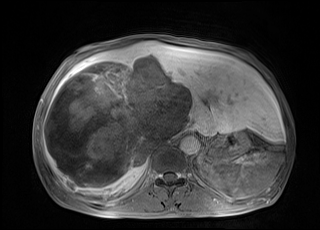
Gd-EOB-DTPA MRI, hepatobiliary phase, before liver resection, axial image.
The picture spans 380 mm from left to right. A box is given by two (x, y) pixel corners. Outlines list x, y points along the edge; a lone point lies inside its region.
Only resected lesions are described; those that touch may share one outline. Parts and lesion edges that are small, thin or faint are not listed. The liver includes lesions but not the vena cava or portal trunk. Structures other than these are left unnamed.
Liver: outline (139, 40) (164, 41) (192, 49) (218, 51) (246, 62) (265, 79) (274, 94) (284, 122) (282, 141) (266, 138) (248, 125) (227, 132) (216, 130) (212, 136) (188, 128) (161, 144) (147, 157) (136, 177) (117, 190) (90, 193) (66, 187) (57, 179) (43, 146) (46, 112) (57, 85) (63, 75) (85, 57) (106, 48) (121, 47). The spleen is seen at outline (272, 152) (282, 153) (284, 155) (282, 166) (275, 179) (267, 188) (248, 196) (239, 197) (236, 195) (219, 178) (213, 169) (213, 166) (217, 164) (227, 162) (248, 162) (263, 156) (266, 153). Focal liver lesion: outline (149, 54) (166, 73) (172, 72) (173, 82) (190, 91) (188, 123) (115, 183) (79, 187) (60, 172) (46, 148) (44, 124) (55, 95) (70, 75) (85, 66) (105, 60) (130, 65), longest diameter 185 mm here, hypointense to the surrounding liver.